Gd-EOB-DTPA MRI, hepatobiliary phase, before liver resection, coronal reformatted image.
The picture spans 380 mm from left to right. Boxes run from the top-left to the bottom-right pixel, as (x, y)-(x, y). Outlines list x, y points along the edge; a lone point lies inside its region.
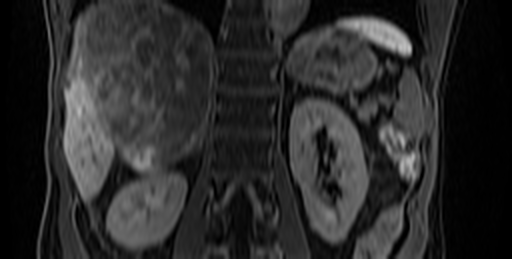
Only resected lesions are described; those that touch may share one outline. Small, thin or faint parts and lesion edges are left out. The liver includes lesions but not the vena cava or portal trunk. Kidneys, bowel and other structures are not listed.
The liver lies at box (62, 0)-(215, 201) and outline (341, 16) (382, 16) (388, 24) (404, 28) (403, 35) (408, 36) (411, 41) (409, 59) (407, 56) (397, 56) (396, 49) (389, 48) (387, 44) (373, 44) (370, 39) (362, 39) (362, 31) (352, 31) (350, 27) (336, 27) (336, 21). Spleen: (396, 69)-(423, 137). The liver lesion is seen at (78, 0)-(215, 173), measuring 136 mm on this slice, hypointense relative to the liver.